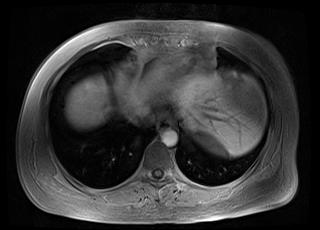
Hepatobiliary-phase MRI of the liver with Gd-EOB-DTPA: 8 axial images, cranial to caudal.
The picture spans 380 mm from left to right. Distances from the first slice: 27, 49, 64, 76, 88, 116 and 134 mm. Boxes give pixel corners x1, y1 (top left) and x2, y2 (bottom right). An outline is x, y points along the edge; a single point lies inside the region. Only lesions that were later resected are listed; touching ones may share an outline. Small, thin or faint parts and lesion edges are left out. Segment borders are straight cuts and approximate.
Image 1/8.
Cuts S2, S4 and S8.
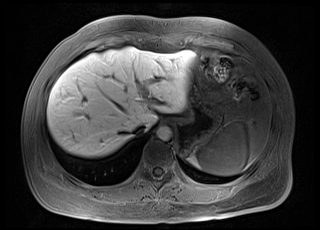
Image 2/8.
Cuts S1, S2, S4, S7 and S8.
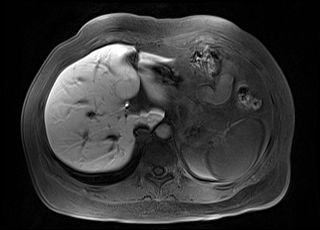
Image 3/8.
Cuts S1, S3, S4, S7 and S8.
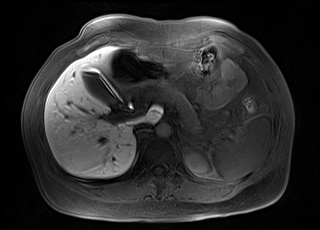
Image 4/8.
Cuts S1, S4, S5 and S6. Liver lesion at x1=72 y1=118 x2=94 y2=136, located in S5, 28 mm across on this slice.
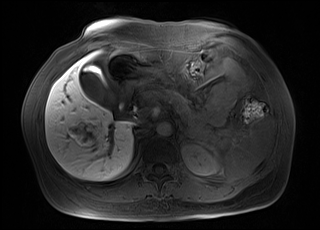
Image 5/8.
Cuts S5 and S6. Liver lesion at x1=68 y1=122 x2=100 y2=146, in S6 with extension into S5, measuring 40 mm on this slice.
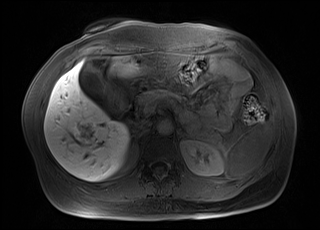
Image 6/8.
Cuts S5 and S6. Liver lesion at x1=75 y1=122 x2=95 y2=143, lying in S5 and S6, 30 mm across on this slice.
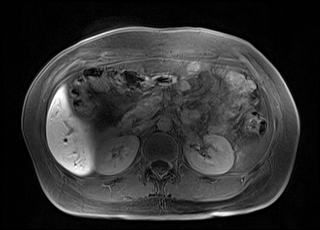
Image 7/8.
Cuts S5 and S6.
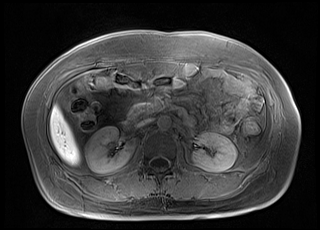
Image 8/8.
Cuts the liver.
Impression: liver lesion in S5 and S6, up to 40 mm across; later resected.